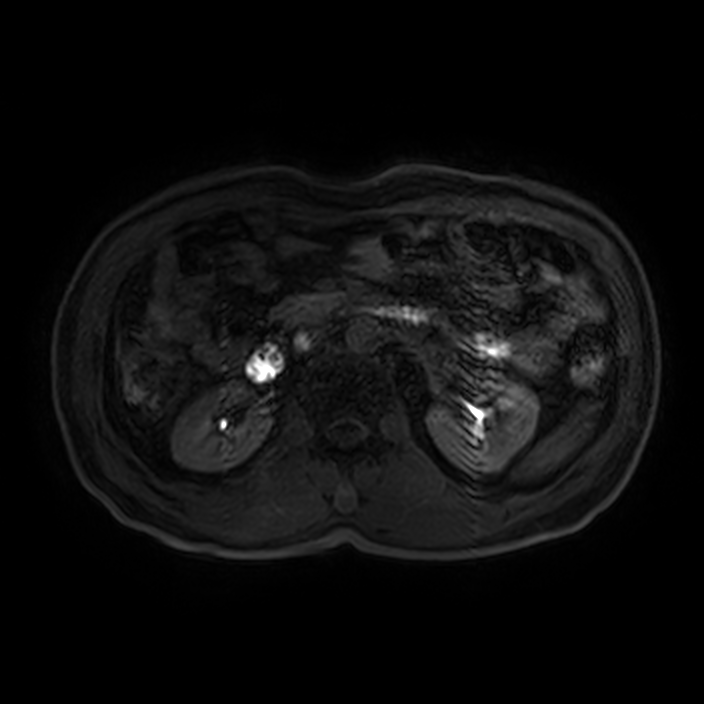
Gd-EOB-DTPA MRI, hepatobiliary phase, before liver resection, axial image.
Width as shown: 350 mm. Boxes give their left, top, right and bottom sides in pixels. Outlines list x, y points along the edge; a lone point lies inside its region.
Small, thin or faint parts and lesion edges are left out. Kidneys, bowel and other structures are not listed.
The spleen is seen at outline (568, 424) (575, 424) (581, 430) (579, 447) (561, 463) (540, 473) (537, 477) (520, 479) (516, 475) (516, 470) (524, 463) (532, 448) (544, 440) (553, 438). Right paraspinal musculature: left=190, top=456, right=341, bottom=537. The left paraspinal musculature occupies left=358, top=456, right=507, bottom=541.